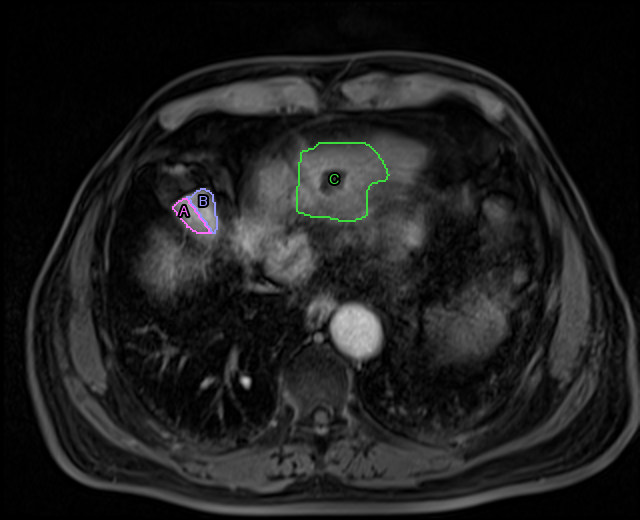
Hepatobiliary-phase MRI of the liver with Gd-EOB-DTPA, axial image, with lettered outlines.
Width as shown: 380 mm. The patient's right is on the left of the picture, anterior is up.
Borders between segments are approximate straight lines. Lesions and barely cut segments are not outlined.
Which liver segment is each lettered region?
A: segment 8
B: segment 4
C: segment 2